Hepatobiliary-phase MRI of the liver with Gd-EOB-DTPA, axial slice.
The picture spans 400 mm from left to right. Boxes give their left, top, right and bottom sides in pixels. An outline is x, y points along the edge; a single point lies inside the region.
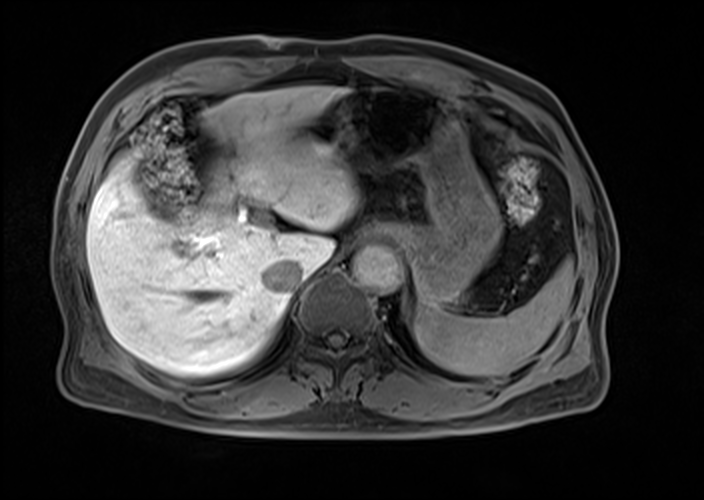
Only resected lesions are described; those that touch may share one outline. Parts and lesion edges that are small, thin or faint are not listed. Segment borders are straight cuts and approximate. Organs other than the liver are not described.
Segment I is seen at left=264, top=234, right=335, bottom=279. Segment II: outline (284, 86) (351, 88) (351, 93) (334, 97) (309, 122) (309, 135) (313, 141) (335, 150) (349, 168) (359, 194) (359, 203) (349, 221) (331, 231) (316, 231) (298, 225) (274, 211) (254, 183) (220, 115) (220, 104) (232, 96). Segment IV is seen at box left=110, top=156, right=135, bottom=177 and outline (212, 106) (219, 106) (223, 127) (231, 136) (253, 183) (261, 192) (261, 195) (236, 195) (233, 211) (242, 224) (273, 232) (265, 245) (200, 215) (204, 186) (222, 159) (222, 140) (208, 131) (200, 119) (200, 110). Segment VII is seen at outline (264, 286) (271, 286) (276, 292) (293, 292) (283, 321) (255, 359) (245, 367) (223, 375) (190, 379) (164, 373) (130, 355) (112, 337) (102, 319) (102, 314) (157, 308). Segment VIII: outline (108, 174) (131, 178) (131, 183) (141, 192) (143, 205) (158, 222) (183, 226) (201, 216) (263, 244) (271, 264) (263, 274) (263, 287) (133, 311) (102, 313) (86, 261) (86, 222) (92, 200).
This slice passes through no resected lesion.